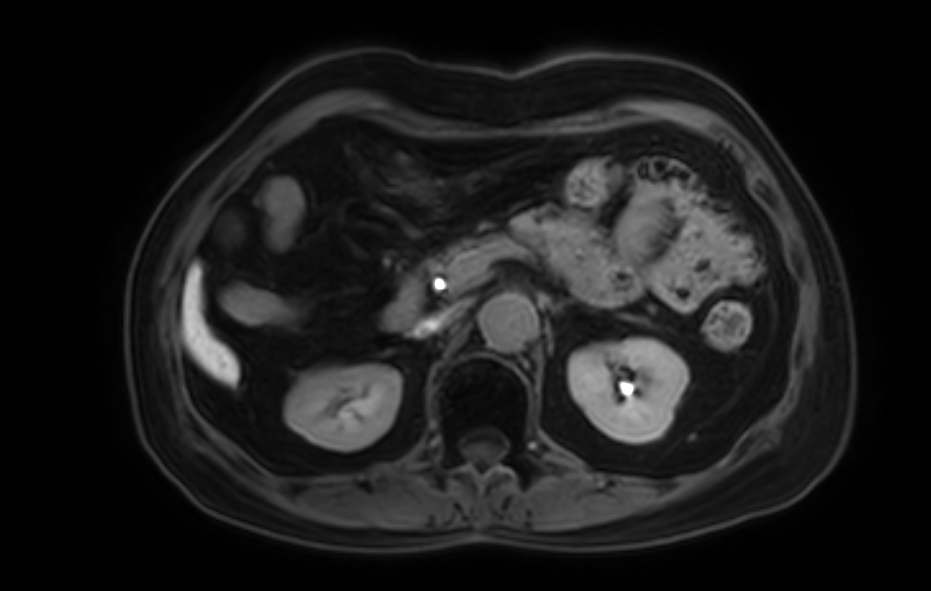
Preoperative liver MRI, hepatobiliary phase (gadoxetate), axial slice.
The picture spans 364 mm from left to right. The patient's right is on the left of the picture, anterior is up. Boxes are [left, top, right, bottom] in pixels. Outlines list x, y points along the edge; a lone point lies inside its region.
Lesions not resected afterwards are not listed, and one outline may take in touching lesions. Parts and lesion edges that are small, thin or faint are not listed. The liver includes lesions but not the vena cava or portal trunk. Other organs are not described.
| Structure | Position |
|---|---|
| liver | outline 192,262 202,264 207,322 216,339 237,362 237,387 227,386 210,375 191,357 184,345 184,282 |
This slice passes through no resected lesion.